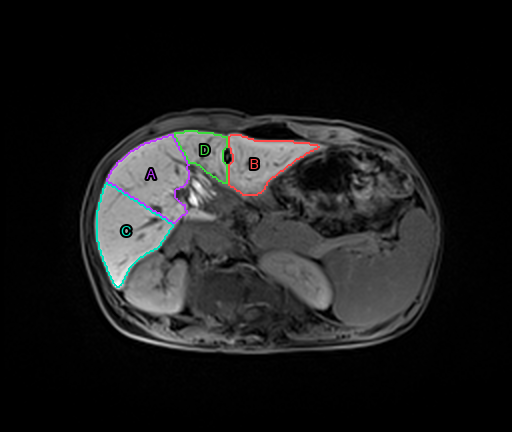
Gadoxetic acid (Gd-EOB-DTPA) enhanced liver MRI, hepatobiliary phase, axial slice, with regions outlined and lettered.
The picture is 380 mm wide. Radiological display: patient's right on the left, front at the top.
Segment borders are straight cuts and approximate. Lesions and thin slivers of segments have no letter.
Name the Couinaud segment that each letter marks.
A: segment V
B: segment III
C: segment VI
D: segment IV